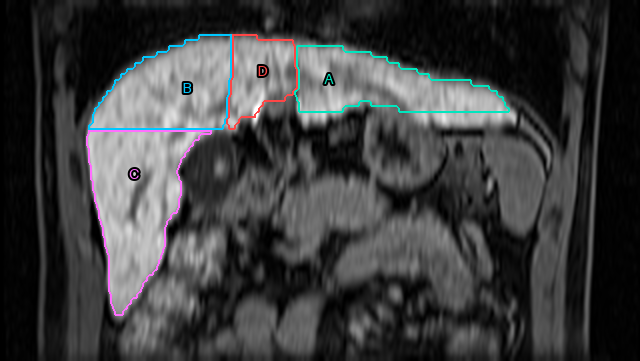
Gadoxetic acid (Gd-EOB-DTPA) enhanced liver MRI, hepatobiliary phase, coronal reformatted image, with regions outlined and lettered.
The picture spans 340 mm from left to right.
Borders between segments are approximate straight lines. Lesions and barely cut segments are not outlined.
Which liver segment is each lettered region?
A: segment II
B: segment VIII
C: segment V
D: segment IV